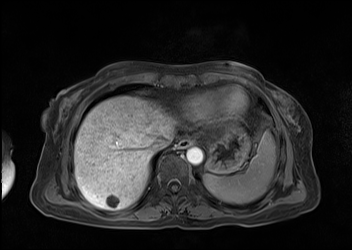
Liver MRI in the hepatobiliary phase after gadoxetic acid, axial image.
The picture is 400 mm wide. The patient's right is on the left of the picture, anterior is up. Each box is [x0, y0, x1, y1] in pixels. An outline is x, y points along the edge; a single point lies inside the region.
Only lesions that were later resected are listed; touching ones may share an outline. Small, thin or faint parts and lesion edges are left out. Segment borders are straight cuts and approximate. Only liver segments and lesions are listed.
Segment 2 is seen at outline 153,114 154,115 157,115 158,116 159,116 160,117 160,119 161,120 161,126 159,128 159,129 158,129 157,130 156,130 156,128 155,127 155,123 154,122 154,120 153,119. Segment 4 is seen at outline 123,97 131,98 140,102 151,112 156,131 155,136 151,141 118,123 91,112 105,101. Segment 7 lies at outline 143,149 150,153 146,164 146,180 141,192 132,202 120,208 108,209 95,205 84,197 75,180 73,159. Segment 8 lies at outline 90,113 118,124 144,137 150,141 150,143 146,149 143,148 73,158 77,135.
No lesion that was later resected is cut by this slice.